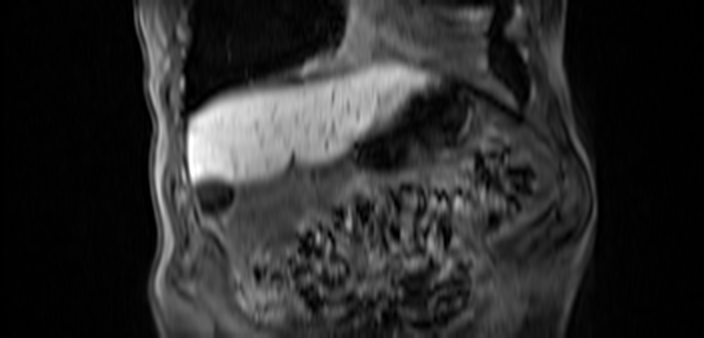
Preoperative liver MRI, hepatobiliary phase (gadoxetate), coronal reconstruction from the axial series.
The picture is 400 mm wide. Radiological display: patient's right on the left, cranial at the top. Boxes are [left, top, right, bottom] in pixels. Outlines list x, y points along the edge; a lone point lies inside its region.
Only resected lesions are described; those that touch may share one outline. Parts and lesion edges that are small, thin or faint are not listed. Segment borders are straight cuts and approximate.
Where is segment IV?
Outline 325,79 337,88 321,101 327,109 317,120 293,133 295,152 282,173 264,184 233,184 222,173 204,173 198,149 188,147 189,116 217,95 235,90 300,90.
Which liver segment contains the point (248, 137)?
Segment IV.
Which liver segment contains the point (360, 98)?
Segment II.
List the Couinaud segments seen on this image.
Segments II, III, IV and V.
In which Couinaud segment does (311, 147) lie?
Segment III.
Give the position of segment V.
Outline 188,148 196,148 197,157 203,159 203,173 200,179 190,178 190,170 188,167.